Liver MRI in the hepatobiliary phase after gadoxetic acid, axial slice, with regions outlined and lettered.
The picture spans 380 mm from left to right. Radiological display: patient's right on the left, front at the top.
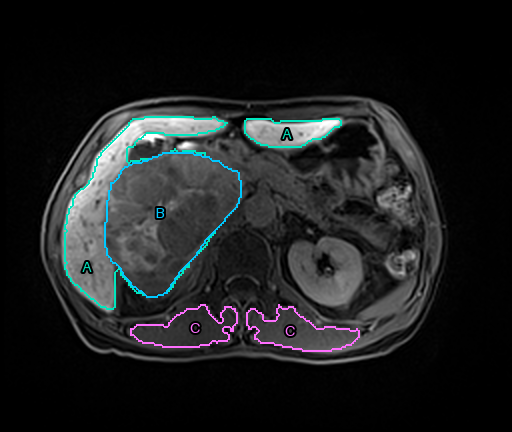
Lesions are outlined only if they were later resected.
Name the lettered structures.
A: liver
B: focal liver lesion (later resected)
C: paraspinal muscle group (erector spinae)